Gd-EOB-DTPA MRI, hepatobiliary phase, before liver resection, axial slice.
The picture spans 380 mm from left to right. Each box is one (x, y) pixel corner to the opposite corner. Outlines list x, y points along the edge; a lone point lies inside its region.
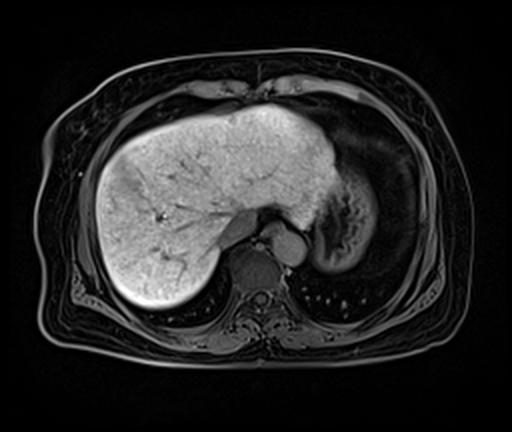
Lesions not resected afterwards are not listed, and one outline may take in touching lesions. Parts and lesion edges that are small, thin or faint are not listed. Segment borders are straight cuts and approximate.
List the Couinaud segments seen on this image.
Couinaud segments II, IV, VII and VIII.
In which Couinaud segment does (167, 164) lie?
Couinaud segment IV.
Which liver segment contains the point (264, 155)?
Couinaud segment II.